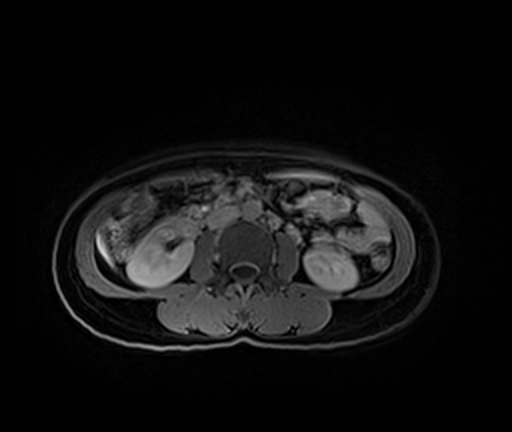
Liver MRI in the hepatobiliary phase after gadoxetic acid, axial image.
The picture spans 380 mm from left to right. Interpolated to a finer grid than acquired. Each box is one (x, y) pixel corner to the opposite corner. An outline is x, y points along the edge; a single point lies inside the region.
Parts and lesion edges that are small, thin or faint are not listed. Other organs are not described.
The right paraspinal musculature occupies (158, 292) to (239, 335). The left paraspinal musculature occupies (250, 294) to (333, 333).